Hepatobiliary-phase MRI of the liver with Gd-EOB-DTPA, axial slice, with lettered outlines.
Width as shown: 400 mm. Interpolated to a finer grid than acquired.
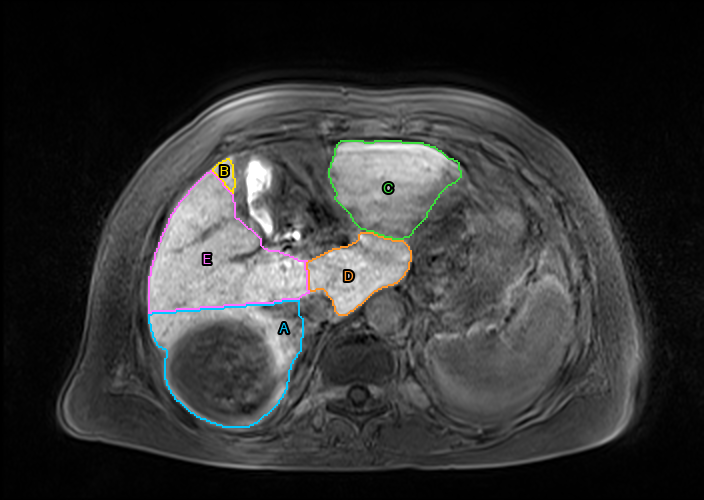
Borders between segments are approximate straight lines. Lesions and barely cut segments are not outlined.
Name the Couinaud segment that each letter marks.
A: Couinaud segment VI
B: Couinaud segment IV
C: Couinaud segment III
D: Couinaud segment I
E: Couinaud segment V